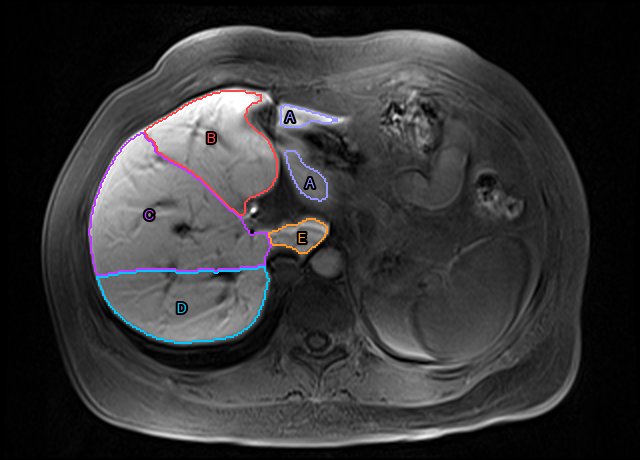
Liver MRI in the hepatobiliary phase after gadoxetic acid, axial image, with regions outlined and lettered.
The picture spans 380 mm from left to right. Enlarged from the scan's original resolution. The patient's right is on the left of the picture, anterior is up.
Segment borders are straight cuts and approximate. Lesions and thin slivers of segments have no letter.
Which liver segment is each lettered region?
A: segment III
B: segment IV
C: segment VIII
D: segment VII
E: segment I